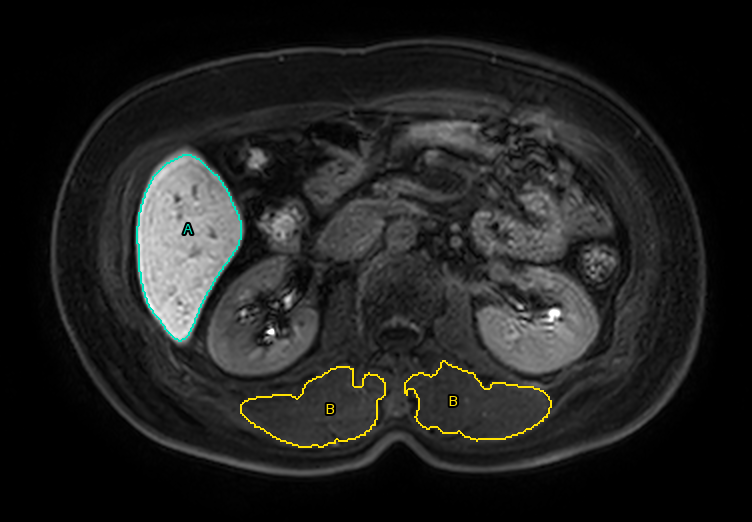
Gd-EOB-DTPA MRI, hepatobiliary phase, before liver resection, axial slice, with regions outlined and lettered.
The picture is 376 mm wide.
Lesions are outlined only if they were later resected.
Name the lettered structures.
A: liver
B: paraspinal muscle group